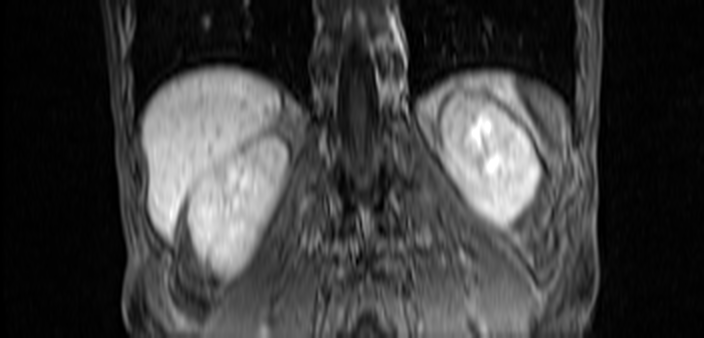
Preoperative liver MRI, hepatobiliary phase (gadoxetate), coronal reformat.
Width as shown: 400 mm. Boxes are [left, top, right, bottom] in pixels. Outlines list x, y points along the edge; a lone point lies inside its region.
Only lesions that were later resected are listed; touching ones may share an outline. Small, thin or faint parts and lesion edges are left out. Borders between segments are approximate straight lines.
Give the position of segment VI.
Outline 142,132 251,132 239,143 236,152 227,152 206,173 191,180 191,188 185,191 177,212 174,237 161,237 150,220 150,165.
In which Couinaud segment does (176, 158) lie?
Segment VI.
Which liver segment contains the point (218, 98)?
Segment VII.
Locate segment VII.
Outline 205,63 234,63 237,69 250,69 272,79 281,96 281,109 273,125 260,131 141,131 138,122 148,96 158,85 183,69 202,69.
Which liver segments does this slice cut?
Segments VI and VII.